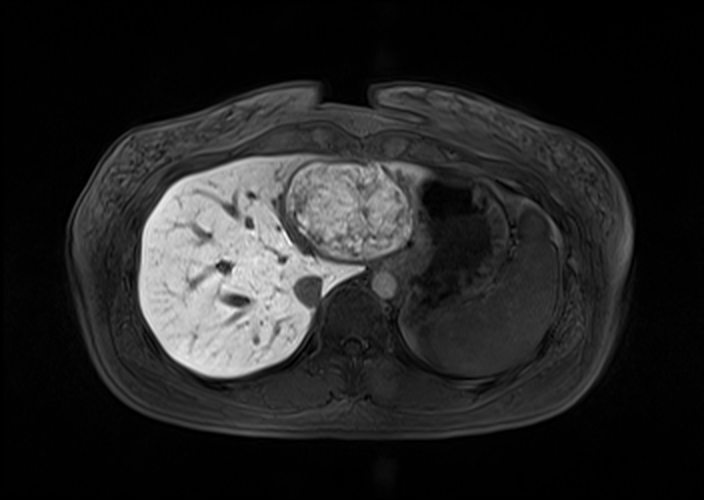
Liver MRI in the hepatobiliary phase after gadoxetic acid, axial slice.
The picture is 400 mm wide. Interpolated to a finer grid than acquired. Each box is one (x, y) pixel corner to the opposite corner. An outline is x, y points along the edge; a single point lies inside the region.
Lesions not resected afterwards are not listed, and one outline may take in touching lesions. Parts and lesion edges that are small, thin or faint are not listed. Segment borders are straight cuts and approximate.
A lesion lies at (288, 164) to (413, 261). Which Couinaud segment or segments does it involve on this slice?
Segment 2, extending into segment 4.
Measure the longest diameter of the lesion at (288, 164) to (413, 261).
About 75 mm.
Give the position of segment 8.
Outline 212,168 215,175 297,256 301,279 293,287 144,315 140,311 138,295 144,222 174,182.
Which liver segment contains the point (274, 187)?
Segment 4.
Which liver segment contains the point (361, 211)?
Segment 2.
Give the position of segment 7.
Outline 282,288 293,288 303,307 311,310 309,329 281,361 243,375 214,377 182,365 166,351 150,324 146,323 146,316.
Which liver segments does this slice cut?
Segments 1, 2, 4, 7 and 8.
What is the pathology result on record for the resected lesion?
Focal nodular hyperplasia.